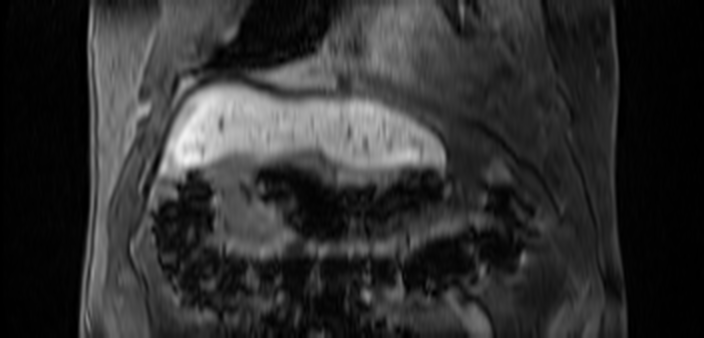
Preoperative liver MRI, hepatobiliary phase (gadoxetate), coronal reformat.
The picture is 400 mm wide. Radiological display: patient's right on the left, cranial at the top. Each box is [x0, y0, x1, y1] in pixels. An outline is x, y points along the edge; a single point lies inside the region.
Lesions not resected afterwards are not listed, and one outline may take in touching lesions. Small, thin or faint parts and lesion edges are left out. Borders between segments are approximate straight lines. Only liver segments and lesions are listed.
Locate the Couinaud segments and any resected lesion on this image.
Segment II occupies [304, 95, 425, 131]. Segment III occupies [314, 132, 447, 173]. Segment IV is seen at [164, 85, 325, 173].